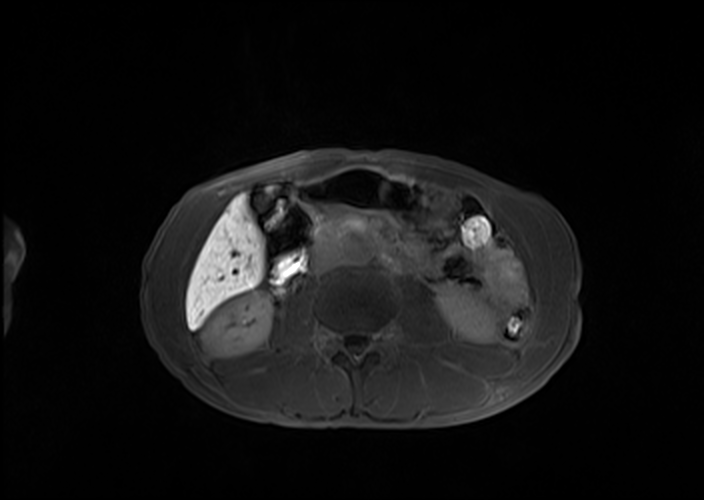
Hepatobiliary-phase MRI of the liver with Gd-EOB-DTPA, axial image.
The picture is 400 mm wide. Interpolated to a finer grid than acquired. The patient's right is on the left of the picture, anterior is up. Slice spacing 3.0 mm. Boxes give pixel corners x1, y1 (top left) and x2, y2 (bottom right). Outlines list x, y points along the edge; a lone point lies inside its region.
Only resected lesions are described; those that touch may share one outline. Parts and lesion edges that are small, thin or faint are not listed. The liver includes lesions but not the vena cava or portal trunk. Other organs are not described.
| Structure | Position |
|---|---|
| liver | outline 236,196 245,196 251,221 263,240 261,279 251,289 226,297 201,325 192,329 186,321 188,282 212,228 |
| right paraspinal muscle group | (313, 394) |
| left paraspinal muscle group | outline 400,356 410,364 439,362 463,370 485,384 485,395 475,405 461,409 428,411 427,407 422,407 411,413 372,415 366,409 366,382 374,374 395,372 |
No lesion that was later resected is cut by this slice.